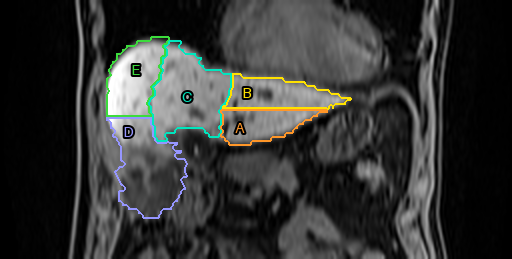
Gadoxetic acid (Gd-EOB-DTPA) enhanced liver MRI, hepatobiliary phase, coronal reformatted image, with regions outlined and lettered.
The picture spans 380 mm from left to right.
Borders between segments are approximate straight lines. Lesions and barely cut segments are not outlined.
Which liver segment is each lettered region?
A: segment III
B: segment II
C: segment IV
D: segment V
E: segment VIII